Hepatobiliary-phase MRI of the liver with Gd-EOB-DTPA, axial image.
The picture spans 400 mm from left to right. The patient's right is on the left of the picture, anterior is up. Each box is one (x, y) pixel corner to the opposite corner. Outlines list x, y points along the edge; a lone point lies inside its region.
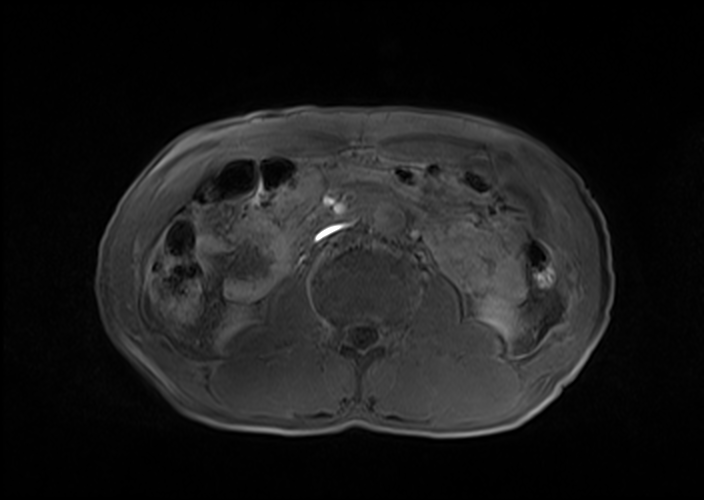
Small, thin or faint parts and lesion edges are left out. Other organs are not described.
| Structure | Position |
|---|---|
| right paraspinal musculature | outline 302,344 337,354 351,364 353,395 348,397 344,393 331,411 307,415 238,411 216,397 212,370 228,364 267,362 |
| left paraspinal musculature | outline 402,354 489,358 503,366 511,376 511,403 503,413 491,419 473,421 426,423 425,419 378,413 372,409 372,398 364,389 364,378 380,358 |